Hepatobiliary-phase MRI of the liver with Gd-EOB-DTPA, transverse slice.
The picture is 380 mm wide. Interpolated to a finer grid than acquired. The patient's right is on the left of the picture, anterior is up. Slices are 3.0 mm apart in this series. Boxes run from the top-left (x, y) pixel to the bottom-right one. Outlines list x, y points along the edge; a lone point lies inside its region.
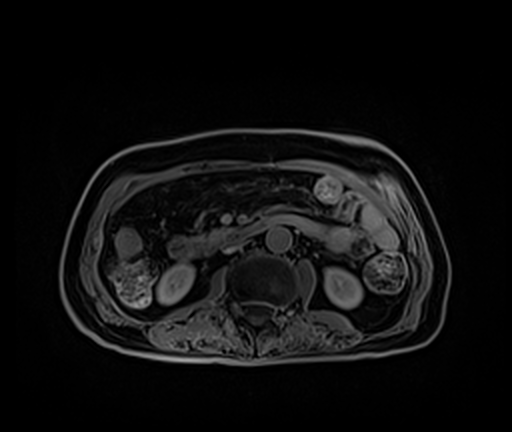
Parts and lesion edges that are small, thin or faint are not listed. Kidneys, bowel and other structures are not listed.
The right back muscle group (paraspinal) is seen at outline 206,302 213,302 223,308 225,315 237,330 237,335 243,340 245,349 224,349 221,353 204,353 201,349 162,351 156,349 148,339 148,330 152,326 183,324 199,312. The left back muscle group (paraspinal) occupies outline 288,310 296,316 305,312 312,324 327,324 332,332 355,330 363,337 357,345 331,351 315,347 262,351 268,336 277,336 288,327 287,323 283,327 274,323 276,316.